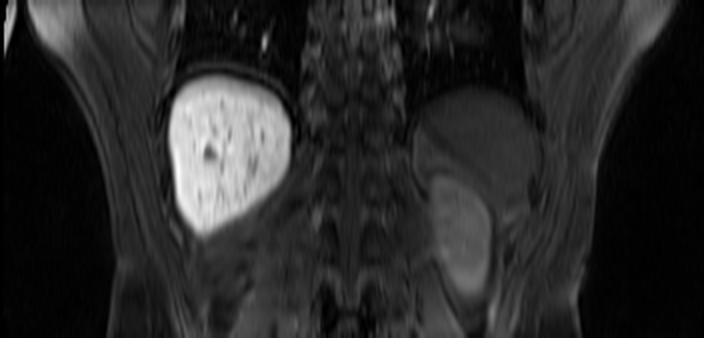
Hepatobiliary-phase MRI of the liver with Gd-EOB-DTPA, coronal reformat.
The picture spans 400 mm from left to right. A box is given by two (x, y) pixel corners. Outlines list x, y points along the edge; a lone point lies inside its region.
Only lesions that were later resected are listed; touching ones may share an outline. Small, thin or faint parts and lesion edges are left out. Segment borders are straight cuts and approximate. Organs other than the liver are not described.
Segment 6 is seen at (211, 188). Segment 7 lies at (217, 113).